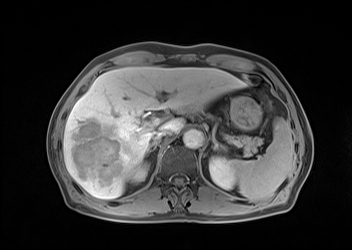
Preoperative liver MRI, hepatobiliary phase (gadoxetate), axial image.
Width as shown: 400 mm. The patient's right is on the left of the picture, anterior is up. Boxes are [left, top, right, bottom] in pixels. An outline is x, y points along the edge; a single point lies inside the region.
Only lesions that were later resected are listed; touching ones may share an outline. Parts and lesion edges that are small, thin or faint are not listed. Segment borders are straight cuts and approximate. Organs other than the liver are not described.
{"S1": "[158, 118, 184, 133]", "S3": "[165, 68, 246, 108]", "S4": "outline 128,67 156,67 164,69 164,90 159,91 155,97 160,103 165,103 165,108 144,109 141,111 97,79 107,72", "S5": "outline 96,80 101,82 142,112 137,118 137,124 143,131 150,134 148,142 66,163 64,139 67,121 75,104 90,89", "S6": "outline 146,143 147,143 147,146 142,158 131,169 123,181 120,194 114,198 101,199 92,196 69,173 66,165 66,164 76,161", "liver lesion": "[72, 118, 130, 187]; lying in S5 and S6; 82 mm across on this slice"}